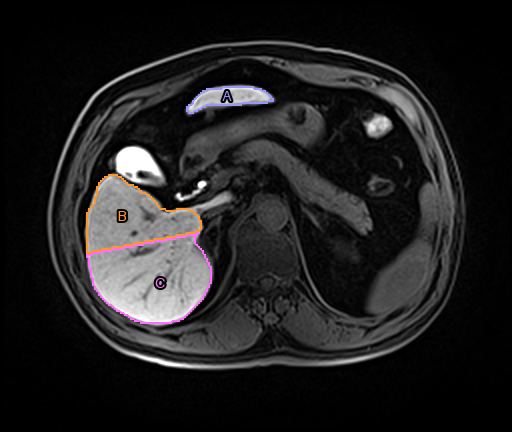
Hepatobiliary-phase MRI of the liver with Gd-EOB-DTPA, transverse slice, with regions outlined and lettered.
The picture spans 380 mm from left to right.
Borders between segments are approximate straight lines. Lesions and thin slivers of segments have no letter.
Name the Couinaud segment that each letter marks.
A: segment III
B: segment V
C: segment VI